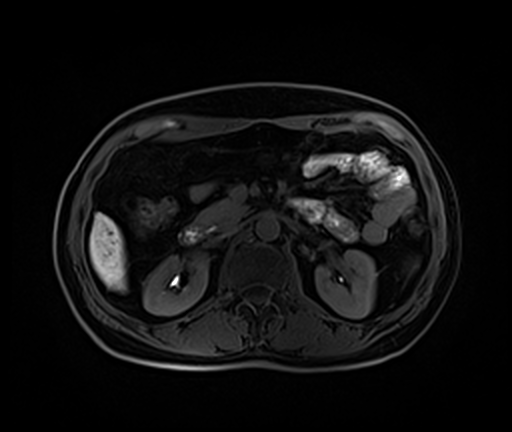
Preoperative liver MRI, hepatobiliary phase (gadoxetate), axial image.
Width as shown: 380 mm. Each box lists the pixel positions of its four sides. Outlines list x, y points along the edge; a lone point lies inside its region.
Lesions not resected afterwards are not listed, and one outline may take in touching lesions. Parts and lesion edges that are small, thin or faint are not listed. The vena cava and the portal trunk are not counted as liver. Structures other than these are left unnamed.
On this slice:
- Liver: outline (96, 214) (103, 214) (106, 218) (109, 218) (115, 224) (119, 234) (121, 259) (123, 260) (123, 287) (121, 289) (110, 287) (102, 279) (92, 261) (90, 234) (92, 233)
- Right paraspinal muscle group: outline (212, 312) (225, 312) (241, 316) (245, 320) (247, 333) (241, 336) (241, 347) (236, 349) (216, 343) (215, 351) (202, 353) (174, 347) (154, 335) (154, 330) (163, 330) (170, 326) (187, 328)
- Left paraspinal muscle group: outline (294, 312) (315, 314) (327, 324) (334, 338) (340, 328) (363, 330) (363, 337) (347, 347) (331, 351) (312, 351) (307, 347) (278, 349) (268, 339) (268, 328) (282, 316) (281, 327) (285, 328) (288, 325) (288, 316)
No resected lesion lies on this slice.